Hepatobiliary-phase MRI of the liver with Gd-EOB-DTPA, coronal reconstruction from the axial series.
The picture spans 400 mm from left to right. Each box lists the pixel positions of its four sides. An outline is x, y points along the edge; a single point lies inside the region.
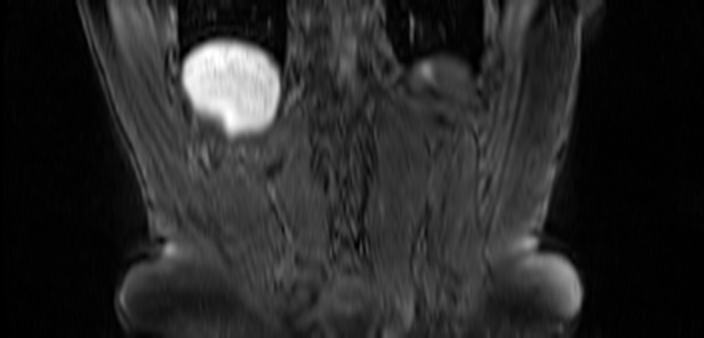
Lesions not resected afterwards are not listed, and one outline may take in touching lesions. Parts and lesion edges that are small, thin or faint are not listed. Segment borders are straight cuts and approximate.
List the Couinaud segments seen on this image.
Segments VI and VII.
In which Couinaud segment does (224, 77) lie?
Segment VII (right posterior section, superior).